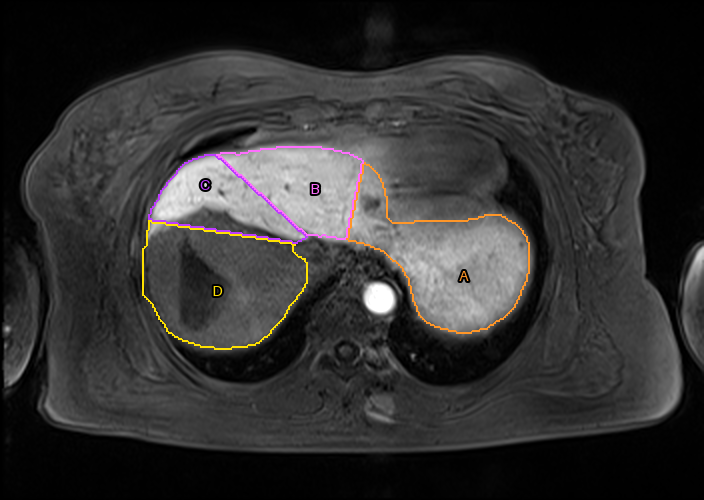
Liver MRI in the hepatobiliary phase after gadoxetic acid, axial image, with regions outlined and lettered.
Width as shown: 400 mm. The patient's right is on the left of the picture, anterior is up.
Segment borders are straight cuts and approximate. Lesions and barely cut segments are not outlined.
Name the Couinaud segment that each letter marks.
A: segment II
B: segment IV
C: segment VIII
D: segment VII